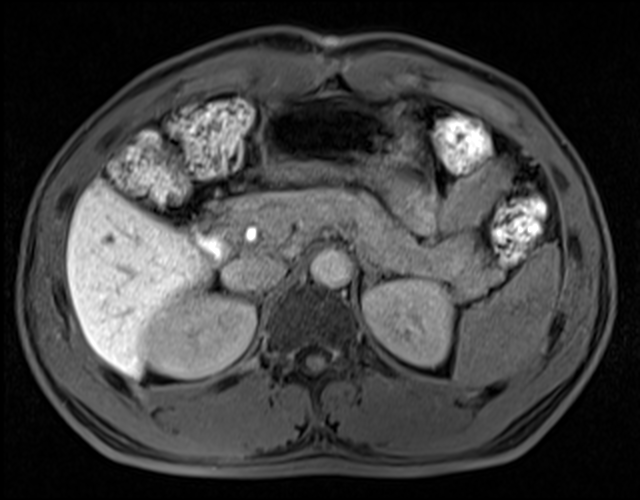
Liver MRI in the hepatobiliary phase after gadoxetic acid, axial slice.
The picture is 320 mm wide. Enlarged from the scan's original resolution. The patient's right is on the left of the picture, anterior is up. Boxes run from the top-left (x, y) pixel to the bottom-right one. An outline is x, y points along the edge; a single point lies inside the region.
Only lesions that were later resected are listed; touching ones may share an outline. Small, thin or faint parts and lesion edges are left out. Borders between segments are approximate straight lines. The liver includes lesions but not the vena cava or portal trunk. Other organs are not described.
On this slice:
- Liver: (68, 182) to (195, 375)
- Spleen: (456, 244) to (557, 383)
- Right back muscle group (paraspinal): (156, 372) to (309, 455)
- Left back muscle group (paraspinal): (322, 374) to (473, 451)
No lesion that was later resected is cut by this slice.